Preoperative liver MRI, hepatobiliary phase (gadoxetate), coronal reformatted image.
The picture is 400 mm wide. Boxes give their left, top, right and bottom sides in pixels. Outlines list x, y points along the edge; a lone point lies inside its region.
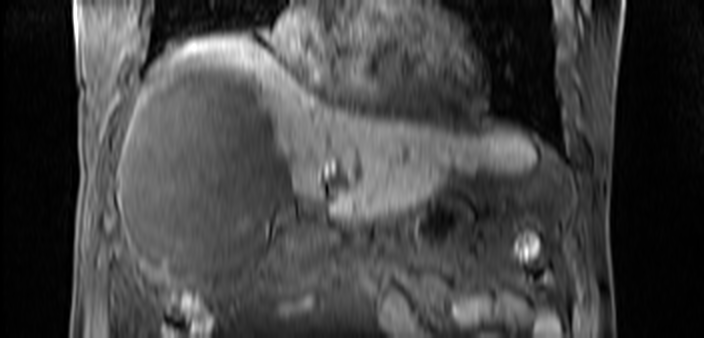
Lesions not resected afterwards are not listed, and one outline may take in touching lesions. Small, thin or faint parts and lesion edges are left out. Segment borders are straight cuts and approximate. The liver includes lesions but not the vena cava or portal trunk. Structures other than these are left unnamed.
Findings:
- Liver: outline (199, 32) (256, 37) (335, 116) (459, 137) (516, 132) (533, 162) (449, 173) (424, 200) (378, 221) (330, 215) (350, 188) (335, 168) (320, 200) (297, 194) (292, 210) (267, 223) (271, 246) (251, 278) (268, 295) (159, 284) (124, 236) (118, 165) (150, 64)
- Liver lesion: outline (181, 58) (240, 63) (293, 159) (293, 194) (267, 223) (271, 246) (251, 273) (239, 268) (238, 279) (216, 284) (157, 279) (132, 246) (120, 199) (140, 107) (158, 88) (160, 64); located in segments V and VIII; longest diameter 132 mm here; darker than the surrounding parenchyma